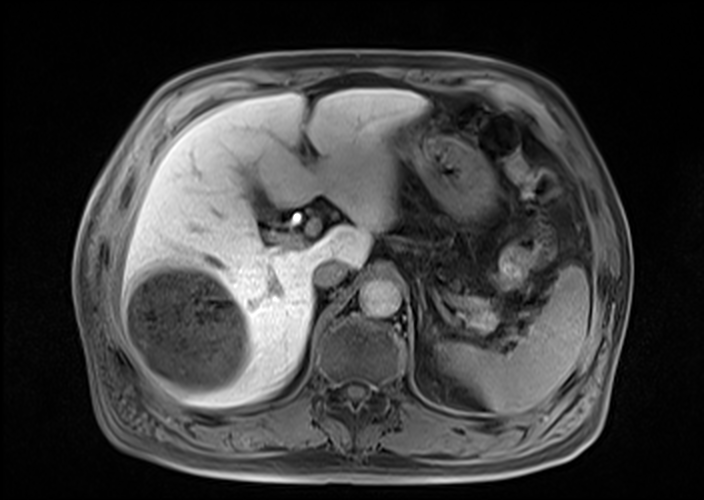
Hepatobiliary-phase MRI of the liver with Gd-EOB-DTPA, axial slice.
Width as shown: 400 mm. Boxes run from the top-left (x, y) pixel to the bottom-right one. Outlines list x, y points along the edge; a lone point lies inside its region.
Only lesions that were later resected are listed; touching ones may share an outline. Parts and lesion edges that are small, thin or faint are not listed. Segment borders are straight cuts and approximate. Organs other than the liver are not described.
Couinaud segment I lies at outline 340,224 359,226 371,236 365,261 359,267 352,267 337,259 314,265 308,250. Couinaud segment III lies at outline 354,88 407,90 425,100 417,115 394,125 383,138 393,166 391,213 389,219 371,233 356,225 325,193 316,195 312,164 320,161 320,152 308,135 308,124 316,104 330,94. Couinaud segment IV occupies outline 280,94 295,94 303,100 303,119 307,122 307,133 301,134 297,144 297,155 313,168 315,195 299,205 276,203 262,184 248,177 202,125 202,120 234,102. Couinaud segment V: outline 200,122 247,176 241,176 245,199 261,243 278,252 307,250 315,266 311,281 122,281 130,242 148,188 172,146. Couinaud segment VI lies at outline 122,282 311,282 311,313 297,363 279,387 251,401 233,405 182,401 140,365 122,321. The hepatic lesion is seen at outline 170,264 205,268 229,284 239,296 249,322 251,353 249,363 233,385 212,389 203,395 186,393 154,379 140,365 126,331 122,304 138,280, lying in Couinaud segment VI, longest diameter 81 mm here, darker than the surrounding parenchyma.